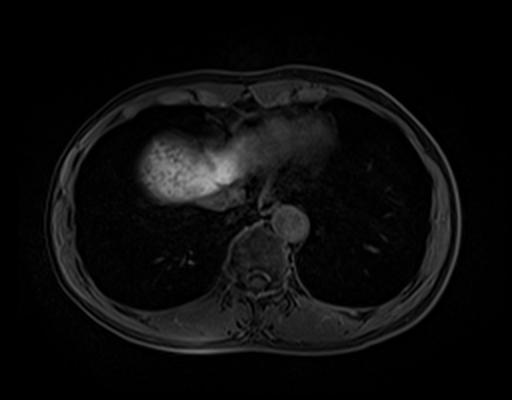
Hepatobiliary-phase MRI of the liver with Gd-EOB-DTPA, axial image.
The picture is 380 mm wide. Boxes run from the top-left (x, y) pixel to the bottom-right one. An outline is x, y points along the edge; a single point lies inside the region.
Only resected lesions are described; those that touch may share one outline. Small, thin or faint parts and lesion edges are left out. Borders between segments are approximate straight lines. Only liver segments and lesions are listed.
{"segment IV (left medial section)": "(220, 168)", "segment VIII (right anterior section, superior)": "(169, 178)"}
No resected lesion lies on this slice.